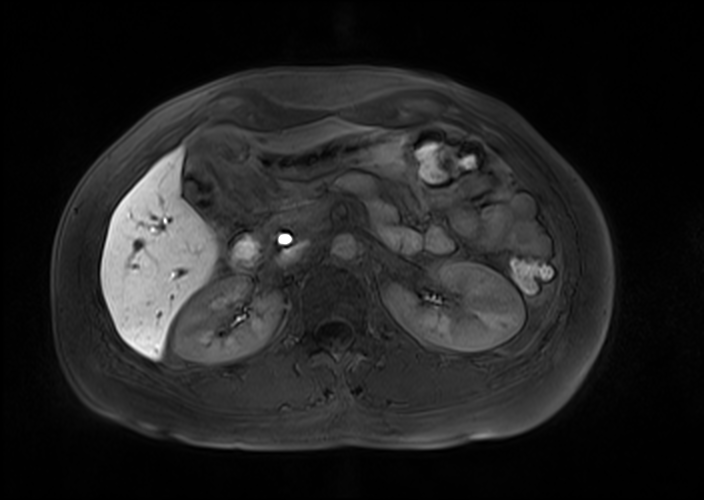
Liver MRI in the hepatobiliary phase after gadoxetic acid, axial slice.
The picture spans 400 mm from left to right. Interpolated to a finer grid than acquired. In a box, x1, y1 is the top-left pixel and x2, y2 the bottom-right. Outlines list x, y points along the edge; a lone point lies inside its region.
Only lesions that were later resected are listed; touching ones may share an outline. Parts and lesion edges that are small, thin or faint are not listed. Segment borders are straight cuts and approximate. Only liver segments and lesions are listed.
Segment 5: outline 178,146 183,146 179,197 199,216 215,244 215,257 207,270 207,281 187,297 112,315 100,281 112,212 122,198. Segment 6 is seen at outline 182,298 185,298 185,301 171,318 161,353 157,357 150,357 132,347 116,329 112,317 116,314.